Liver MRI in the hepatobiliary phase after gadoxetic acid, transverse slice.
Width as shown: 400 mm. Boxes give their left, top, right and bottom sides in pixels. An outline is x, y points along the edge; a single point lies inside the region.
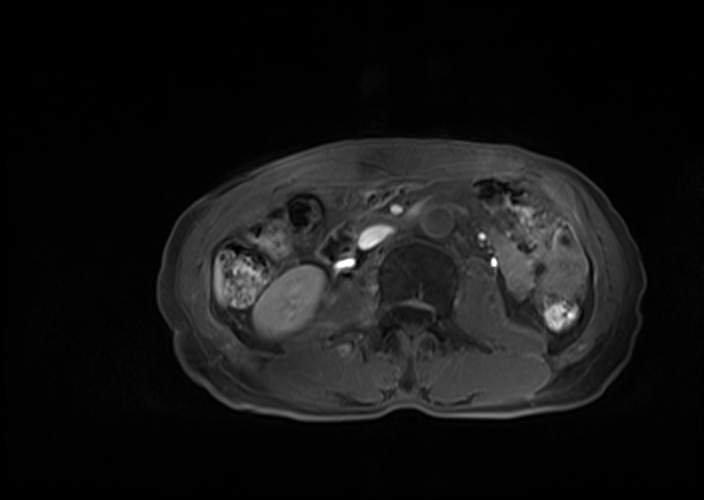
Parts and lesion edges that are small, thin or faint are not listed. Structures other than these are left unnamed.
On this slice:
- Right paraspinal musculature: (317, 371)
- Left paraspinal musculature: outline (474, 348) (541, 356) (549, 368) (549, 379) (525, 397) (507, 403) (474, 403) (471, 399) (430, 403) (427, 387) (414, 389) (418, 379) (414, 370) (424, 358) (434, 352) (447, 356) (452, 350) (471, 352)